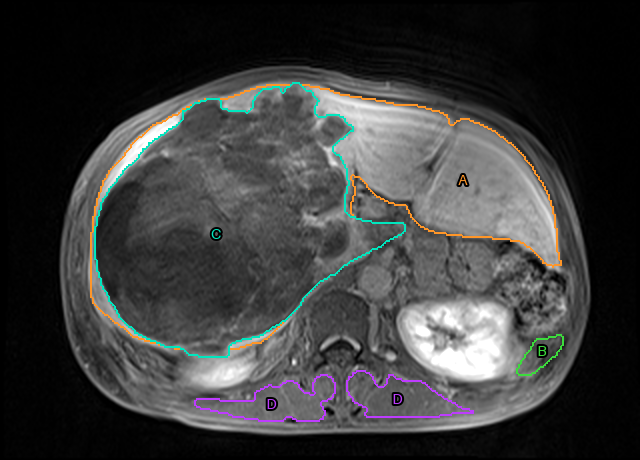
Gadoxetic acid (Gd-EOB-DTPA) enhanced liver MRI, hepatobiliary phase, axial image, with regions outlined and lettered.
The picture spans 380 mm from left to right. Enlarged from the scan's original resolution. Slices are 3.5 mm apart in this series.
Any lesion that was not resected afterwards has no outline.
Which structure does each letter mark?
A: liver
B: spleen
C: hepatic lesion (later resected)
D: back muscle group (paraspinal)